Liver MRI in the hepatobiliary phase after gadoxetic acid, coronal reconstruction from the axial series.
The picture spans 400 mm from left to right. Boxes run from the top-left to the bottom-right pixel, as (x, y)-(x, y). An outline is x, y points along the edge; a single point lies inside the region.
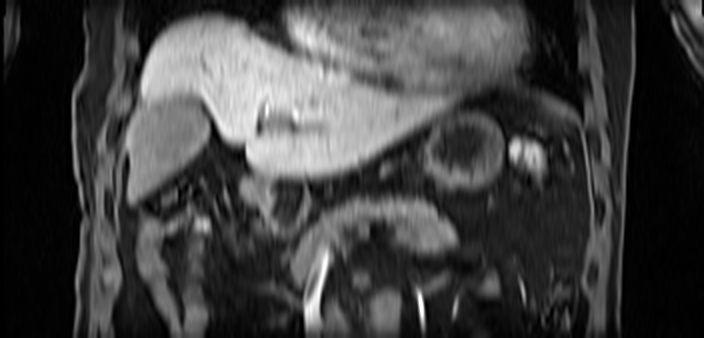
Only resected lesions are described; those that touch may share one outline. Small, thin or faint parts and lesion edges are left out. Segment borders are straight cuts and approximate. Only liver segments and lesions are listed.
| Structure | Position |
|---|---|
| segment II | (343, 103) |
| segment III | (306, 153) |
| segment IV | (214, 67) |
| segment V | (153, 155) |
| segment VIII | (148, 115) |
| liver lesion | (128, 95)-(207, 168); in segments IV, V and VIII; 51 mm across on this slice; darker than the surrounding parenchyma |